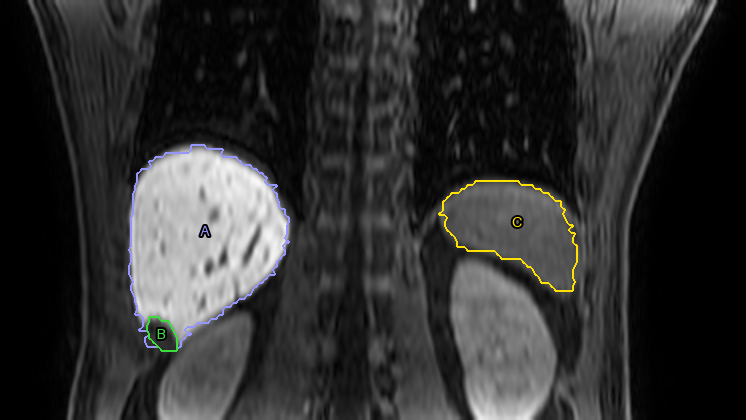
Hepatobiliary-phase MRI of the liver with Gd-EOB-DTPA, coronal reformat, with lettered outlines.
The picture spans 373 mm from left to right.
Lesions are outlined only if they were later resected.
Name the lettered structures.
A: liver
B: focal liver lesion (later resected)
C: spleen